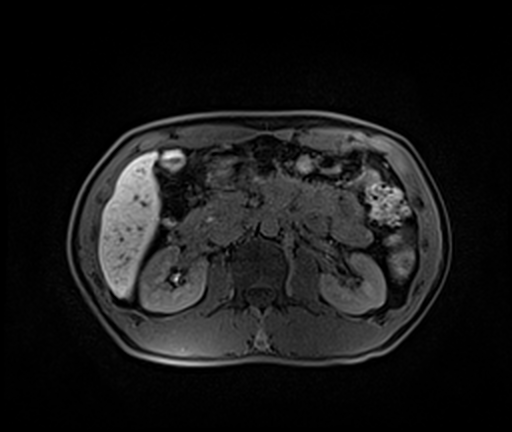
Liver MRI in the hepatobiliary phase after gadoxetic acid, transverse slice.
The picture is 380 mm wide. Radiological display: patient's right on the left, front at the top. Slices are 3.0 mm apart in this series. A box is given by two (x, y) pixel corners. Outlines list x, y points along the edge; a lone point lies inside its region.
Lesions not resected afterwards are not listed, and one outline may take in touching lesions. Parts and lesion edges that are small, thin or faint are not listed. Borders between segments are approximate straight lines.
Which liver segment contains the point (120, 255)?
Segment VI.
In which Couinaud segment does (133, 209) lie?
Segment V.
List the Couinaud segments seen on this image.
Segments V and VI.